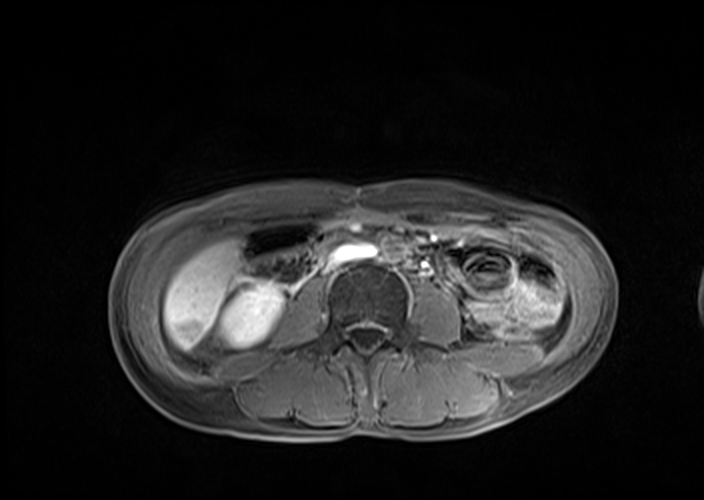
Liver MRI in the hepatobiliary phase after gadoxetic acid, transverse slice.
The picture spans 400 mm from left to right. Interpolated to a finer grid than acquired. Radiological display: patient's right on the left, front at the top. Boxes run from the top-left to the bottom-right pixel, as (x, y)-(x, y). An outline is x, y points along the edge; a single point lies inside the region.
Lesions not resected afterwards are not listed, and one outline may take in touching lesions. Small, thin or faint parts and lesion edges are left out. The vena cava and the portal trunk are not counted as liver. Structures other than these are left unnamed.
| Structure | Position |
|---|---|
| liver | outline (226, 240) (237, 242) (235, 271) (225, 276) (225, 297) (217, 317) (191, 349) (182, 349) (166, 333) (164, 304) (170, 286) (176, 274) (194, 256) |
| right paraspinal musculature | outline (290, 354) (317, 356) (332, 372) (339, 372) (349, 380) (349, 419) (310, 421) (291, 409) (275, 417) (254, 417) (244, 409) (240, 403) (240, 390) (244, 384) (249, 384) (268, 366) |
| left paraspinal musculature | outline (430, 350) (471, 360) (484, 372) (493, 372) (497, 378) (499, 401) (483, 413) (474, 413) (473, 417) (446, 417) (443, 421) (392, 421) (386, 417) (382, 394) (392, 383) (386, 379) (386, 366) (394, 358) (431, 358) |
No resected lesion lies on this slice.